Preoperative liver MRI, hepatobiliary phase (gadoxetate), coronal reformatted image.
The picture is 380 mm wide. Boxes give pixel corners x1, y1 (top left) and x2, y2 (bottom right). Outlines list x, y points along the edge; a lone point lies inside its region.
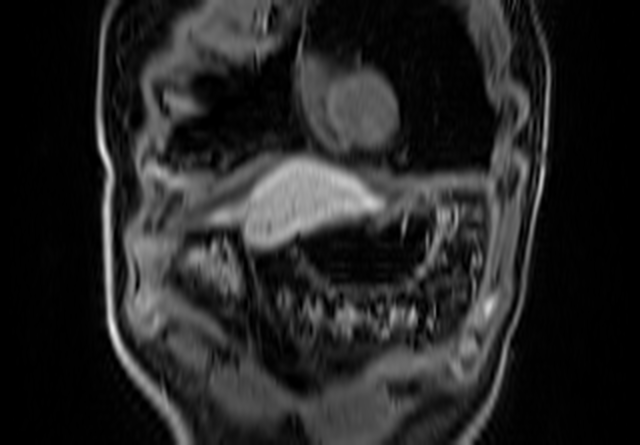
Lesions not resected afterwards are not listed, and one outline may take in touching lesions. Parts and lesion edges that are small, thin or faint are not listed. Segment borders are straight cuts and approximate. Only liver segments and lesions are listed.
Segment II (left lateral section, superior): outline 291,157 314,157 329,167 350,172 365,191 264,191 272,172. Segment III (left lateral section, inferior) is seen at outline 259,192 368,192 375,198 375,205 367,206 365,211 357,211 355,216 337,216 335,221 321,221 310,232 294,232 292,237 277,242 274,247 255,247 246,236 244,213. Segment IV (left medial section) lies at outline 271,172 263,191 257,193 241,216 233,216 231,221 214,221 216,213 221,212 223,207 242,207 262,178 268,177.
No lesion that was later resected is cut by this slice.